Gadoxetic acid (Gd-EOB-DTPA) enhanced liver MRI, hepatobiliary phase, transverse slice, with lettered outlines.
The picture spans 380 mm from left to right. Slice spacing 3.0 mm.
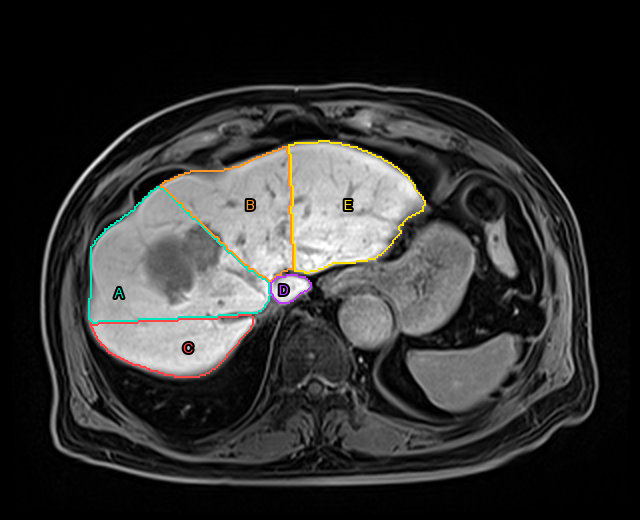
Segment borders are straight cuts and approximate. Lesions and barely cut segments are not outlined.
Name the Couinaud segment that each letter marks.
A: S8
B: S4
C: S7
D: S1
E: S2